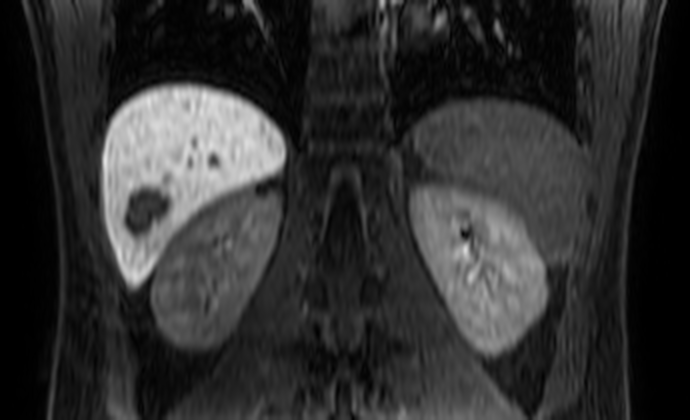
Liver MRI in the hepatobiliary phase after gadoxetic acid, coronal reformatted image.
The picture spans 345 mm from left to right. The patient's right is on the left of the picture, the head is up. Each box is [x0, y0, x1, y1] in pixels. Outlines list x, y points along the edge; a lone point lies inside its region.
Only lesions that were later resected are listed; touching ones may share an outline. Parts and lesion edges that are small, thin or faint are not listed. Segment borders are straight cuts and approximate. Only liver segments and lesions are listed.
{"segment VI": "outline 104,168 277,170 264,179 225,191 199,207 169,237 147,274 138,283 129,283 106,226", "segment VII": "outline 167,84 216,88 256,108 277,129 285,145 281,166 104,167 108,129 120,109 135,96", "liver lesion": "outline 139,184 164,184 163,194 169,201 167,214 151,221 151,234 144,239 135,239 124,226 130,193 138,192; in segment VI; longest diameter 31 mm here; darker than the surrounding parenchyma"}